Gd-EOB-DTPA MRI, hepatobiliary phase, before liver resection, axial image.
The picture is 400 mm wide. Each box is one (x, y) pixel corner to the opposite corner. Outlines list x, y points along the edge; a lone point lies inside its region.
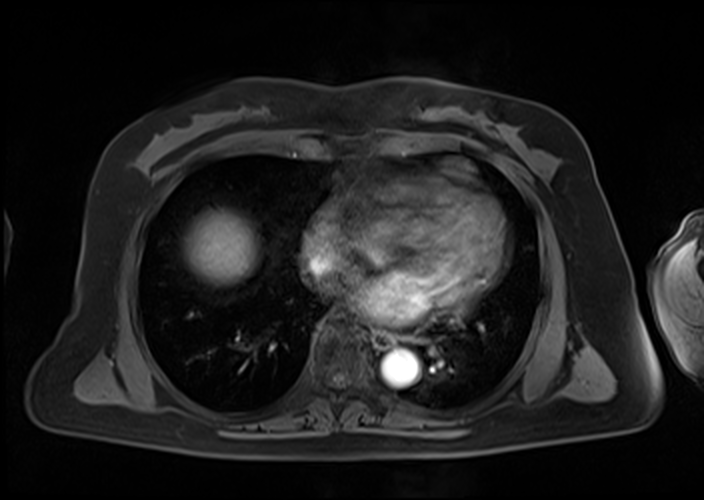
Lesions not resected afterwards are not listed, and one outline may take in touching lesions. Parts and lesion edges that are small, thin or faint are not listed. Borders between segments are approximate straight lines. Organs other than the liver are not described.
Located structures:
- Segment IV: outline 216,216 229,216 230,218 237,220 245,228 245,231 247,232 247,239 244,239 241,235 238,235 233,231 230,231 227,227 216,223 212,219
- Segment VIII: outline 210,220 247,240 251,248 247,267 233,277 212,277 192,261 192,238
This slice passes through no resected lesion.